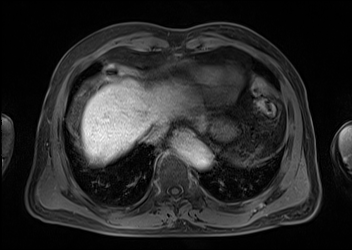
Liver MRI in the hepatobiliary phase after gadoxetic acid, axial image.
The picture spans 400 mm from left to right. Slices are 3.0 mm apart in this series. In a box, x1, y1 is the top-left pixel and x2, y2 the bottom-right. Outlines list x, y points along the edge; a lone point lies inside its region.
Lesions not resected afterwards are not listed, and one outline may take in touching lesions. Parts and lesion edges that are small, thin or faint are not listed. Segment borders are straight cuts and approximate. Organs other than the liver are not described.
Segment II (left lateral section, superior) lies at outline 164,83 175,83 185,87 188,92 196,99 196,102 185,113 160,121 158,120 158,114 162,84. Segment IV (left medial section): outline 126,79 134,80 149,90 161,84 157,120 154,120 149,125 147,125 87,105 95,94 102,88. Segment VII (right posterior section, superior) occupies outline 126,145 130,145 122,152 104,162 93,162 90,160 86,153 87,152. Segment VIII (right anterior section, superior): outline 87,106 148,126 131,144 86,152 82,135 82,120.